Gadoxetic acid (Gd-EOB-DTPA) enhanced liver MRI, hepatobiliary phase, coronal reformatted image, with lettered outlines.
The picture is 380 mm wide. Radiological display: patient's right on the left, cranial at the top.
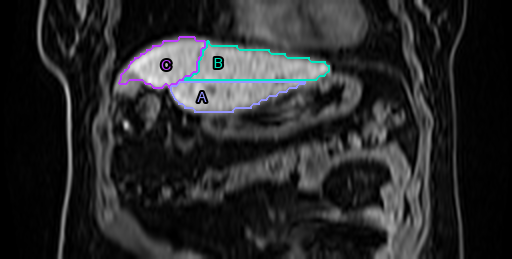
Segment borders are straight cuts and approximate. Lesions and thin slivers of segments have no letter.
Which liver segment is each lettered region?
A: segment III
B: segment II
C: segment IV